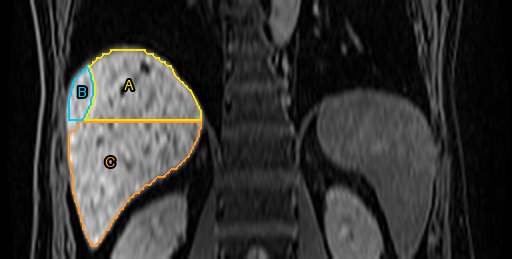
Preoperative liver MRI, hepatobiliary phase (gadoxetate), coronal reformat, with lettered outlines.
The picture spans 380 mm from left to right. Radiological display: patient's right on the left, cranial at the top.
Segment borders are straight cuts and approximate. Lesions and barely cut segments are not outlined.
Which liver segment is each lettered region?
A: segment VII (right posterior section, superior)
B: segment VIII (right anterior section, superior)
C: segment VI (right posterior section, inferior)